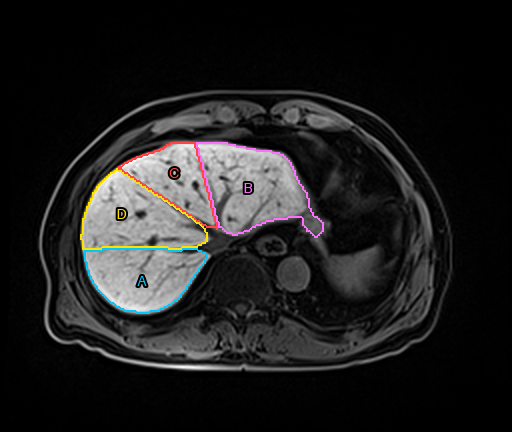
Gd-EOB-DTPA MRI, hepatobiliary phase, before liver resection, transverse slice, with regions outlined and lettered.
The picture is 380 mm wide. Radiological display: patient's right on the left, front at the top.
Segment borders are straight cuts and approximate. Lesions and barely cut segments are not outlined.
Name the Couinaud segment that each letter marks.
A: segment VII
B: segment II
C: segment IV
D: segment VIII